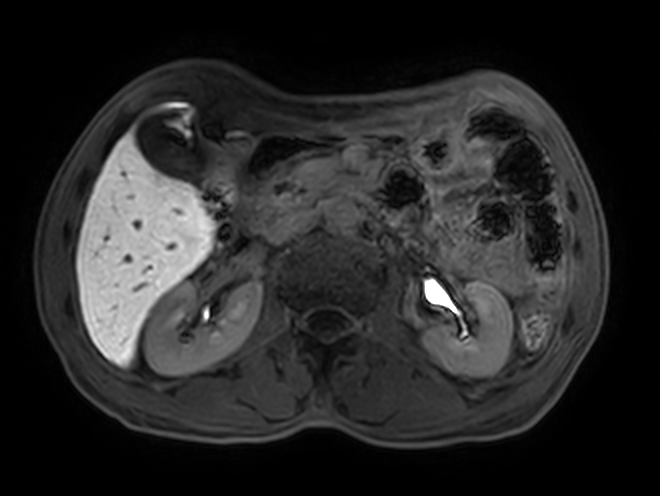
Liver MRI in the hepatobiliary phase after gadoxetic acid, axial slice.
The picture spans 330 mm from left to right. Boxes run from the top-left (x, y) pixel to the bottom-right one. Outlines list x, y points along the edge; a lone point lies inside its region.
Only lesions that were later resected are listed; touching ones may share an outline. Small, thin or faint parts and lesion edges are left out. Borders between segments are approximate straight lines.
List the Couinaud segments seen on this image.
Segments V and VI.
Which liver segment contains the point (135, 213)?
Segment V (right anterior section, inferior).
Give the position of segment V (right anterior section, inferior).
Outline 124,136 133,138 143,159 156,172 193,188 199,205 211,220 209,249 203,257 76,263 94,186 112,150.